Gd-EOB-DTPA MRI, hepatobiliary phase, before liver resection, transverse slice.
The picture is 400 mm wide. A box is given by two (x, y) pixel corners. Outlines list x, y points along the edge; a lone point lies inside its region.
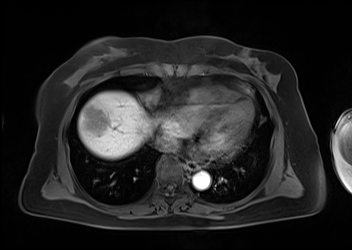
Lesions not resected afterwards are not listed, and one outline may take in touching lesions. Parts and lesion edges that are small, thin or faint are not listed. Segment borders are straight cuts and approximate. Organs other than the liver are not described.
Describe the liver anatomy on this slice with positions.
Segment IV (left medial section): (121, 104). Segment VIII (right anterior section, superior): (105, 134). Focal liver lesion: (80, 107)-(109, 137), lying in segment VIII, longest diameter 38 mm here, hypointense relative to the liver.